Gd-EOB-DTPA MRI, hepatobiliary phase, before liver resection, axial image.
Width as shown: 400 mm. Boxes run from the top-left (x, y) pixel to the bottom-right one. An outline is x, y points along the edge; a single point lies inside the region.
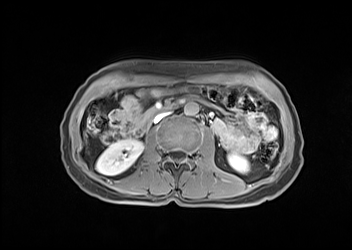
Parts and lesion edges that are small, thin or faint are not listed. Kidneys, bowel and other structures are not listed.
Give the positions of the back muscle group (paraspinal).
Right back muscle group (paraspinal): (116, 169) to (172, 195). Left back muscle group (paraspinal): (179, 173) to (244, 198).